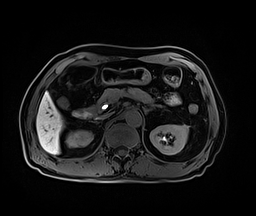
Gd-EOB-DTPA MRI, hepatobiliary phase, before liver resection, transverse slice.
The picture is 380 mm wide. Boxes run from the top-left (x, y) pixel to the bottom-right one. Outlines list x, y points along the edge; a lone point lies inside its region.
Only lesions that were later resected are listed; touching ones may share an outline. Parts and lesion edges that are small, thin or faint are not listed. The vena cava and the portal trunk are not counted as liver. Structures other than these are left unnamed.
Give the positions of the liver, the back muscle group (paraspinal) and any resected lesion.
The liver occupies outline 45,92 47,92 53,105 60,116 61,128 58,134 58,153 51,153 47,151 41,145 37,132 37,115 40,103. The right back muscle group (paraspinal) occupies outline 100,153 103,153 110,160 116,162 119,165 119,168 114,170 111,174 74,174 62,171 59,167 60,164 85,164 91,162. Left back muscle group (paraspinal): outline 139,156 146,157 152,163 154,163 156,165 173,167 179,166 181,169 172,176 150,177 146,175 136,174 134,171 126,169 124,167 124,165 127,161 133,161.